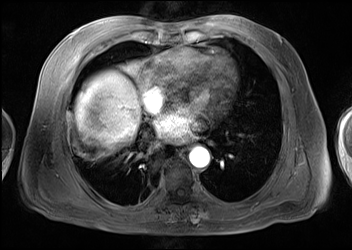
Hepatobiliary-phase MRI of the liver with Gd-EOB-DTPA, axial image.
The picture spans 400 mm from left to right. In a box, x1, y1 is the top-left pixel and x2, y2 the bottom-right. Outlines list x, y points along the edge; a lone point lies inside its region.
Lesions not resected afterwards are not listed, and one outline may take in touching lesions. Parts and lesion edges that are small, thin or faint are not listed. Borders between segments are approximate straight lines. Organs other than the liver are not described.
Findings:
- Segment VIII: x1=75 y1=68 x2=139 y2=147
- Focal liver lesion: outline 99,86 100,86 100,94 102,96 100,102 100,111 102,114 98,118 103,125 109,127 104,131 100,131 92,127 85,118 85,112 90,103 92,94; lying in segment VIII; measuring 52 mm on this slice